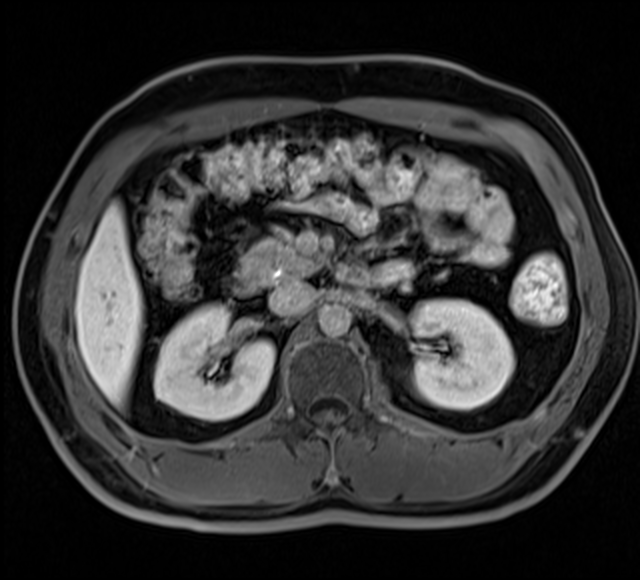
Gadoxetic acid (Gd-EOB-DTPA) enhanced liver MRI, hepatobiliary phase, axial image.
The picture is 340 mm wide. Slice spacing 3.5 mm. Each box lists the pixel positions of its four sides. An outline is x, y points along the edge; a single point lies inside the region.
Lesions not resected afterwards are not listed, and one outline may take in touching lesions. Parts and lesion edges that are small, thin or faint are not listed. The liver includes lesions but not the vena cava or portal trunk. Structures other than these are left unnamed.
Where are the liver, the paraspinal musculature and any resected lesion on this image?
The liver occupies outline (110, 206) (117, 206) (121, 214) (139, 302) (137, 343) (123, 397) (117, 403) (108, 399) (86, 365) (78, 339) (76, 313) (82, 264). The right paraspinal musculature occupies outline (272, 438) (285, 442) (294, 458) (304, 440) (321, 442) (325, 467) (311, 482) (311, 493) (299, 499) (261, 503) (208, 501) (172, 489) (160, 479) (154, 467) (156, 460) (170, 450) (219, 456) (225, 460) (230, 448) (247, 450). The left paraspinal musculature lies at outline (390, 428) (418, 444) (420, 440) (456, 446) (493, 442) (503, 452) (503, 467) (489, 485) (463, 497) (404, 501) (396, 495) (391, 501) (372, 501) (356, 491) (344, 448) (352, 438) (377, 440) (380, 432) (385, 434).
No resected lesion lies on this slice.